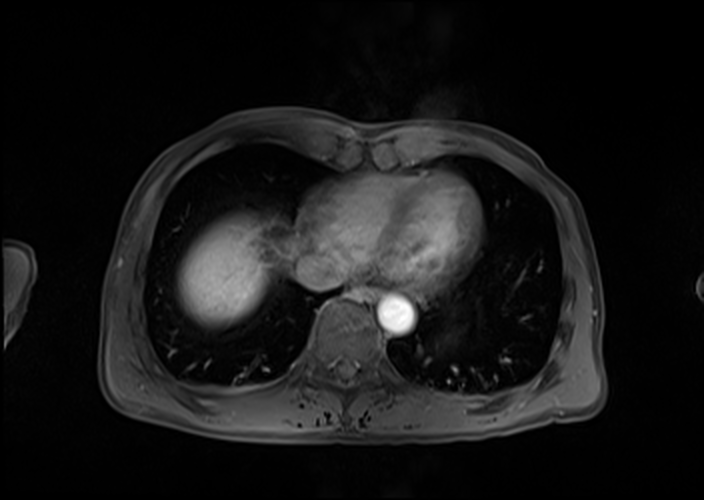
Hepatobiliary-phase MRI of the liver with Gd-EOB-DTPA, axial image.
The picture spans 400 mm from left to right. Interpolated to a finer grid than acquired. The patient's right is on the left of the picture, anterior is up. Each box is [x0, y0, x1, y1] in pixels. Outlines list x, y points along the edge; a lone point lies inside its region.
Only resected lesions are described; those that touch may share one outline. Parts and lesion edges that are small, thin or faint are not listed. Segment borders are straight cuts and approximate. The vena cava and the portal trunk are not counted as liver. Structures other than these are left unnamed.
The liver is seen at [184, 220, 263, 319].
This slice passes through no resected lesion.